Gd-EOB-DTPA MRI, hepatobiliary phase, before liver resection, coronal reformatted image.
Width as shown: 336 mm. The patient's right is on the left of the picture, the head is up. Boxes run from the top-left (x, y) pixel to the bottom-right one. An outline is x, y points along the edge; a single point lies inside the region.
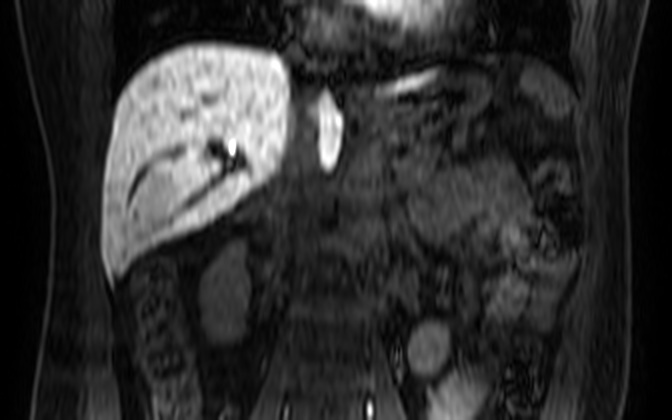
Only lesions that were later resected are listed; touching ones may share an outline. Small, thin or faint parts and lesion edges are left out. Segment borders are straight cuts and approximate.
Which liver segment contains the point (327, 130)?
S1.
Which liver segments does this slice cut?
S1, S2, S5 and S8.